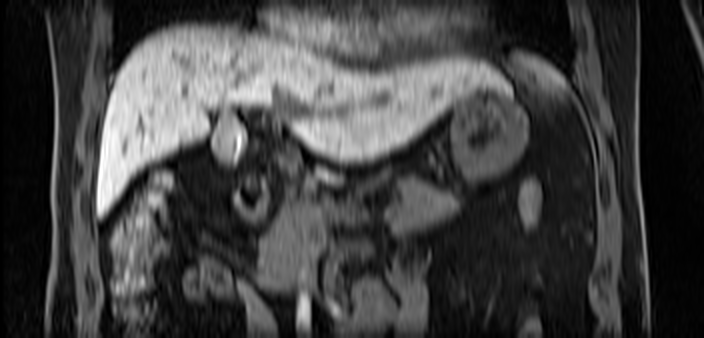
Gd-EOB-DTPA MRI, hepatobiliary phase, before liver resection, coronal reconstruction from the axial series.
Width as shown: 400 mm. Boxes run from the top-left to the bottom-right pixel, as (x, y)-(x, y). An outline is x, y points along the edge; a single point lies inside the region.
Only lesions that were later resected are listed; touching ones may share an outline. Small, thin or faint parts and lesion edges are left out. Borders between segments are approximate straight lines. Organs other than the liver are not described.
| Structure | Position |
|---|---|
| Couinaud segment II | (425, 89) |
| Couinaud segment III | (343, 139) |
| Couinaud segment IV | (287, 73) |
| Couinaud segment V | (129, 143) |
| Couinaud segment VIII | (189, 70) |
This slice passes through no resected lesion.